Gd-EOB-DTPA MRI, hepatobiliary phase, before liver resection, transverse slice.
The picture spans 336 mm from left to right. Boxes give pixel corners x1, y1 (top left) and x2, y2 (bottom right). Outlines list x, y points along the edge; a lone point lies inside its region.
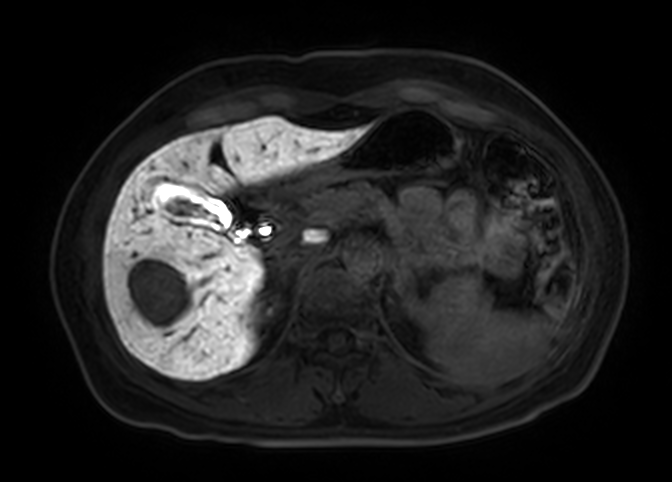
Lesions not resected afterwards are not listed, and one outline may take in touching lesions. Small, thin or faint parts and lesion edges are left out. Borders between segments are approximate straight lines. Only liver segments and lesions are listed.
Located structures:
- Segment III (left lateral section, inferior): outline 264,116 277,116 310,130 345,132 361,128 363,133 349,147 331,157 255,181 244,181 228,165 222,151 220,132
- Segment IV (left medial section): outline 208,130 217,132 217,137 209,148 207,159 235,182 229,193 210,193 167,179 162,179 150,189 130,177 158,148 184,136
- Segment V (right anterior section, inferior): outline 128,178 151,190 143,202 148,214 163,212 176,226 201,230 222,244 245,250 257,260 259,269 106,293 104,242 110,216
- Segment VI (right posterior section, inferior): outline 244,270 261,270 261,275 249,302 253,349 241,365 205,379 174,377 142,361 118,337 106,294
- Liver lesion: outline 148,258 173,264 189,284 191,305 171,325 150,323 134,305 128,289 130,268; lying in segment VI with extension into segment V; 36 mm across on this slice; hypointense relative to the liver